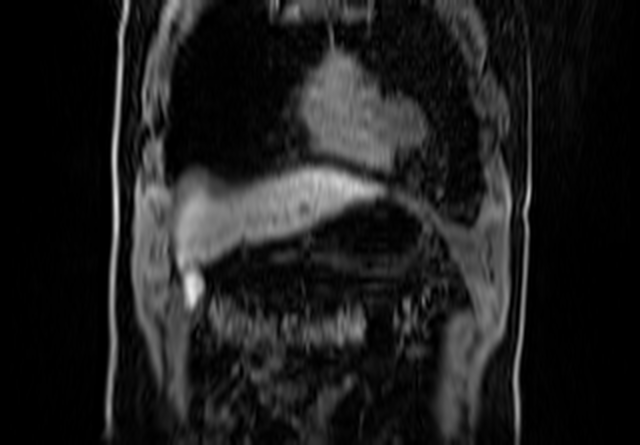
Hepatobiliary-phase MRI of the liver with Gd-EOB-DTPA, coronal reformat.
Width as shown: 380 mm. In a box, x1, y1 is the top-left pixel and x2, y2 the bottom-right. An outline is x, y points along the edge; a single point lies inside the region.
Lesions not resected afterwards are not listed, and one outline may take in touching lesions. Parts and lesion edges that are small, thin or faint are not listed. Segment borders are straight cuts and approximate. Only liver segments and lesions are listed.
Findings:
- Couinaud segment II: x1=260 y1=167 x2=381 y2=212
- Couinaud segment III: x1=246 y1=212 x2=325 y2=242
- Couinaud segment IV: x1=178 y1=182 x2=269 y2=257
No resected lesion lies on this slice.